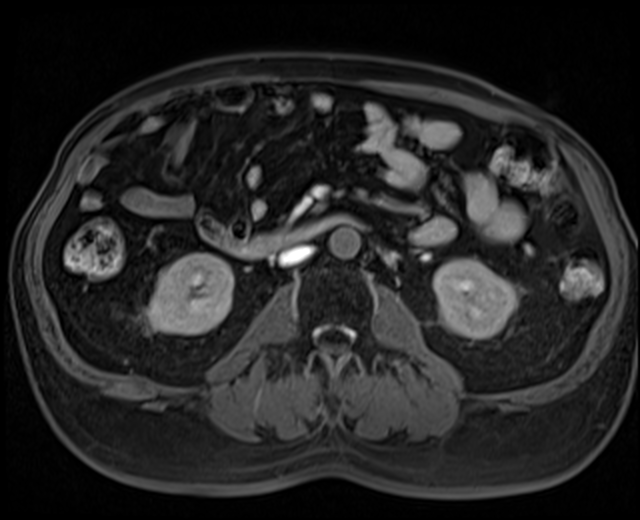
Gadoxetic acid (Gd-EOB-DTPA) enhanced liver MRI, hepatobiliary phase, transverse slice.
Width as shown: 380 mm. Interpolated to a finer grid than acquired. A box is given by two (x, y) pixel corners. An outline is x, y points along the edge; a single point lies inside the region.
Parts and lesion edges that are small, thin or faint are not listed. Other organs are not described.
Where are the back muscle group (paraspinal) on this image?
Right back muscle group (paraspinal): (210, 374)-(319, 441). The left back muscle group (paraspinal) lies at (344, 370)-(455, 441).